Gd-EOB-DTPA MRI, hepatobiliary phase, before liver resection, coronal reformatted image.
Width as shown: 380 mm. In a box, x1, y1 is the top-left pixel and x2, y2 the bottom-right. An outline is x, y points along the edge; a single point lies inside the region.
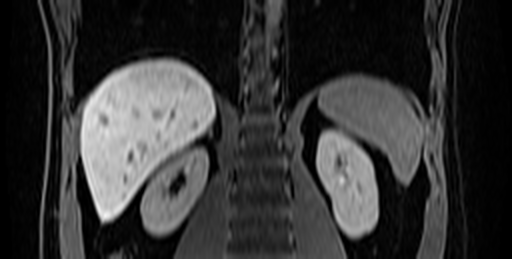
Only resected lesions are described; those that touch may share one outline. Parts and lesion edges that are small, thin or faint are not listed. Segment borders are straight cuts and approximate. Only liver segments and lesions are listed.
Segment VI lies at outline 84,113 213,113 213,116 198,137 194,137 182,149 168,153 159,161 131,195 127,205 114,218 103,222 96,209 82,160. Segment VII occupies outline 140,61 179,61 181,65 189,65 191,69 195,69 211,90 213,112 84,112 88,98 111,73 116,69 122,69 124,65 138,65. The liver lesion occupies outline 101,113 104,113 105,114 105,116 107,118 107,124 102,124 102,122 100,120 100,114, located in segment VI, 9 mm across on this slice, darker than the surrounding parenchyma.